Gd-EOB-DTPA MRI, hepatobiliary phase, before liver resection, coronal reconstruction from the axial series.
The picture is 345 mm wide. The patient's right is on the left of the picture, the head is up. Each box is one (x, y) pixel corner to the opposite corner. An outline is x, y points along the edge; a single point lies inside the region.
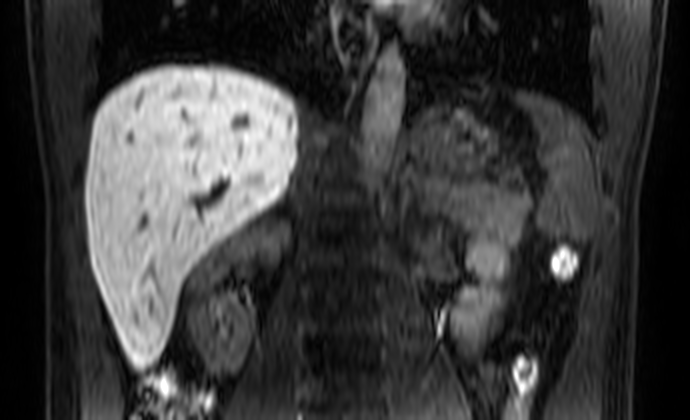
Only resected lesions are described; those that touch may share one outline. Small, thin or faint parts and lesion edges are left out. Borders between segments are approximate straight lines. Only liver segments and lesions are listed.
{"segment VI": "outline 90,168 289,168 287,182 277,198 215,239 185,273 167,338 146,367 137,367 132,362 94,274 86,218 86,177", "segment VII": "outline 163,64 216,64 276,88 291,105 293,166 89,167 94,121 104,101 121,84"}